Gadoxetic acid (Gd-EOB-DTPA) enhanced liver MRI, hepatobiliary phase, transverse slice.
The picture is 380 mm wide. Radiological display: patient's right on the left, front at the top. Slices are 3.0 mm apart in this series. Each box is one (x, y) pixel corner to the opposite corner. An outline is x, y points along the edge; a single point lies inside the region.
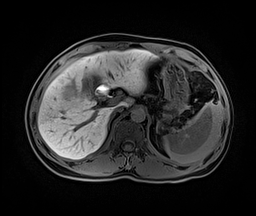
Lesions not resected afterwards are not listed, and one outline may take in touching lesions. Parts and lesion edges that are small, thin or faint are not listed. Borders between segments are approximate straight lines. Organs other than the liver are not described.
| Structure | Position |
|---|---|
| S1 | (126, 103) |
| S3 | (127, 67) |
| S4 | (85, 67) |
| S5 | (60, 100) |
| S6 | (76, 137) |
| lesion | (58, 79) to (63, 83) and (62, 83) to (76, 100); located in S5; longest diameter 27 mm here (largest piece); darker than the surrounding parenchyma |